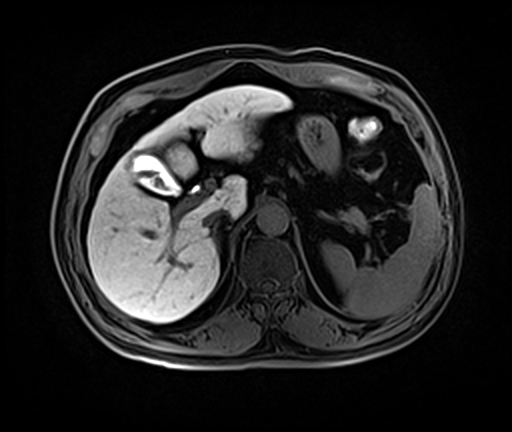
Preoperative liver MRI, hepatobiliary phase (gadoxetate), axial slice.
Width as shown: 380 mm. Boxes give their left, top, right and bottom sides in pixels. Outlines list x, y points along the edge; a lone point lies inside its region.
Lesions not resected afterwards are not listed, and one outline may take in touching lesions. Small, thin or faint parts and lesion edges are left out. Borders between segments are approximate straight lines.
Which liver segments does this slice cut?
Segments I, III, IV, VII and VIII.
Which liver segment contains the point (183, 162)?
Segment IV.